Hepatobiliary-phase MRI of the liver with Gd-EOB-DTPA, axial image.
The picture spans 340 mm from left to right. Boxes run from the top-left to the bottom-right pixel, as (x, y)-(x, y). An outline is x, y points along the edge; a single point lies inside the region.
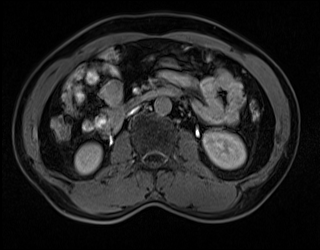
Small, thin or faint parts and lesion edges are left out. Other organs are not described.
On this slice:
- Right paraspinal musculature: (72, 172)-(152, 212)
- Left paraspinal musculature: (157, 172)-(236, 211)